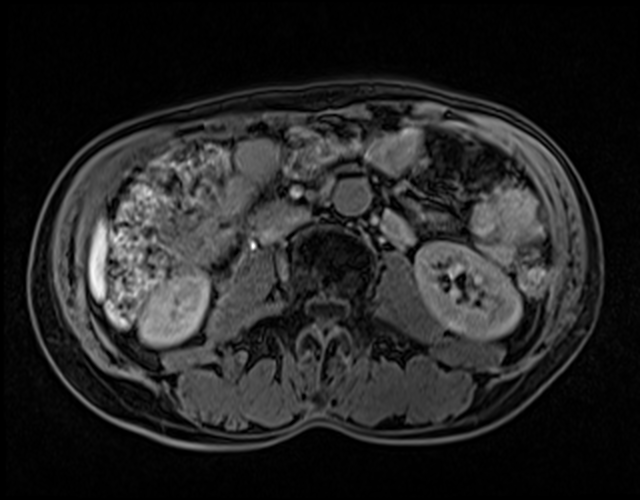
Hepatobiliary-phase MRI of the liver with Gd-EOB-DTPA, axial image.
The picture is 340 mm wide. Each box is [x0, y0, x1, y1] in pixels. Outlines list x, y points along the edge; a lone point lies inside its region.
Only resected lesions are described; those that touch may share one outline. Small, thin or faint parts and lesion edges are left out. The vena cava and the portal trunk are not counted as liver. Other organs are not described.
{"liver": "[90, 220, 105, 301]", "right paraspinal muscle group (erector spinae)": "[178, 352, 315, 427]", "left paraspinal muscle group (erector spinae)": "[328, 350, 471, 423]"}
This slice passes through no resected lesion.